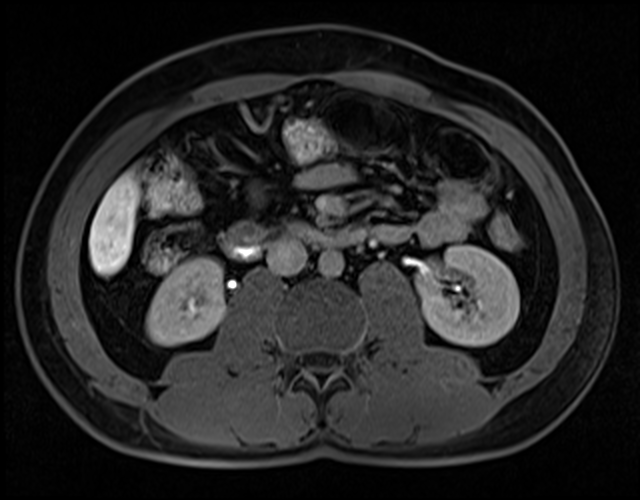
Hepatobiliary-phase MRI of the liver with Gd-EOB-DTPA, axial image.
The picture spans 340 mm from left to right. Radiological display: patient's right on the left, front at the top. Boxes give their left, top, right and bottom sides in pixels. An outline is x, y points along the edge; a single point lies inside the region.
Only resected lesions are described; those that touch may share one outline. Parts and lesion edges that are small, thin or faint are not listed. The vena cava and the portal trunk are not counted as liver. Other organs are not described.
The liver lies at outline (124, 174) (129, 174) (137, 186) (129, 251) (115, 271) (102, 273) (94, 267) (90, 255) (92, 222) (106, 192). The right back muscle group (paraspinal) lies at outline (232, 382) (269, 382) (271, 395) (278, 400) (303, 396) (311, 404) (311, 427) (285, 445) (246, 443) (241, 439) (208, 441) (174, 431) (158, 413) (158, 400) (170, 388) (186, 384) (227, 386). The left back muscle group (paraspinal) is seen at outline (384, 368) (391, 368) (402, 376) (431, 368) (467, 378) (491, 396) (491, 411) (483, 421) (447, 435) (420, 439) (414, 427) (403, 439) (354, 443) (336, 431) (330, 415) (332, 404) (342, 394) (367, 394) (364, 382).
This slice passes through no resected lesion.